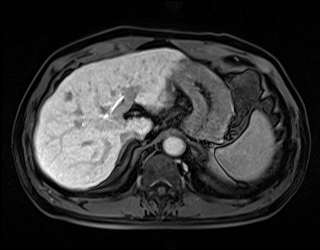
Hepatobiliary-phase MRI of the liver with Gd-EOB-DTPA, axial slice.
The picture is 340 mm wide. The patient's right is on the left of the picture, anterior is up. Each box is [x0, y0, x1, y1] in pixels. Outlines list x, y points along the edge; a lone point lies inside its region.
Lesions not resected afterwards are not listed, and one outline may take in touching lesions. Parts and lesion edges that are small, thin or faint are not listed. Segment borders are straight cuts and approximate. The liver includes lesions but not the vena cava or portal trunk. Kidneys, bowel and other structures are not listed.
The liver lies at outline 163,48 181,54 176,66 165,79 163,103 151,107 138,102 135,90 129,87 112,110 104,108 122,125 133,118 145,118 151,123 144,135 124,131 119,136 120,148 108,175 93,185 72,188 45,172 37,158 35,133 44,104 65,78 84,65. The spleen is seen at outline 255,112 261,113 268,124 269,130 272,133 271,156 265,167 253,177 235,177 220,164 219,159 216,157 216,152 218,149 235,144 246,133. The hepatic lesion occupies outline 67,91 70,91 70,92 73,95 72,101 65,102 65,101 64,100 64,93, located in S8, longest diameter 14 mm here, darker than the surrounding parenchyma.